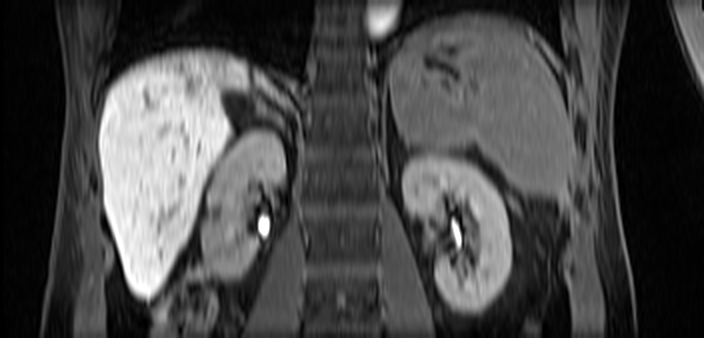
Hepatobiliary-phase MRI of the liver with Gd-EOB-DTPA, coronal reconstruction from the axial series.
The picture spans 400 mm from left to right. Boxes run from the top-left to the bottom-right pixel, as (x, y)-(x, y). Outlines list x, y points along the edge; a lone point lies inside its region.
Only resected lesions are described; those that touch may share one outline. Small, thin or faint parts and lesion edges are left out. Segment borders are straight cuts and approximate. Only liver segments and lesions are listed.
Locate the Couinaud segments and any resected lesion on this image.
Segment VI is seen at outline (102, 116) (226, 116) (231, 128) (219, 162) (201, 191) (187, 241) (152, 300) (139, 300) (128, 289) (112, 228) (106, 220) (98, 146). Segment VII occupies outline (184, 48) (219, 48) (221, 53) (230, 53) (233, 58) (246, 58) (249, 88) (242, 94) (221, 94) (221, 115) (102, 115) (108, 91) (135, 63) (142, 63) (145, 58) (158, 58) (161, 53) (182, 53).